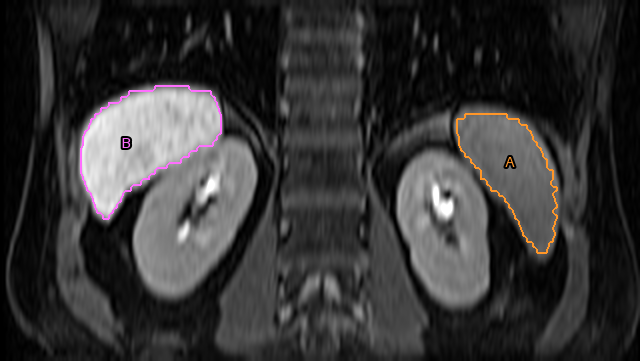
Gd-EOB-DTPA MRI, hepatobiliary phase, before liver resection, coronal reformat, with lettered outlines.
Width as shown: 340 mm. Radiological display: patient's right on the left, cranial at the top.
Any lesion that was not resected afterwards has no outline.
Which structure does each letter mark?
A: spleen
B: liver